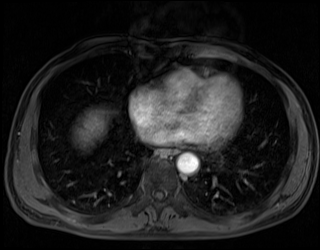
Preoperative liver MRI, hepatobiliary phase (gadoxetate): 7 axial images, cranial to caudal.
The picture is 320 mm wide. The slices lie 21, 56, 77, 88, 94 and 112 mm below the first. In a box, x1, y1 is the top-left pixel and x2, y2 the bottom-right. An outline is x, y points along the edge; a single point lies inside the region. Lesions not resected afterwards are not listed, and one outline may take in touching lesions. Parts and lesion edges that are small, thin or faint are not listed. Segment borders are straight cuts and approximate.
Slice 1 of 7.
Cuts segment 8.
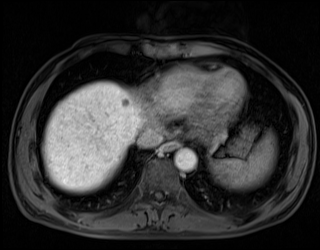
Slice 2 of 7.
Cuts segments 4, 7 and 8.
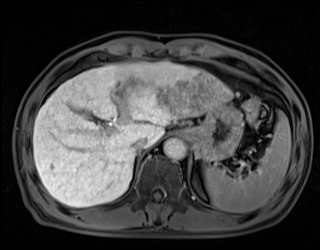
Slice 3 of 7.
Cuts segments 1, 2, 4, 7 and 8. Focal liver lesion at outline 200,72 220,81 229,99 199,114 171,118 157,107 154,94 134,93 128,121 118,124 111,91 119,81 135,76 146,84 172,86, lying in segment 2, partly also segment 4, 120 mm across on this slice, hypointense to the surrounding liver.
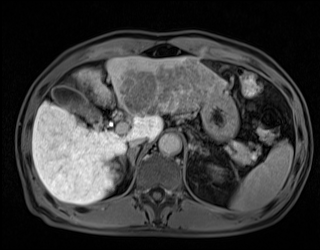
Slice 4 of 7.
Cuts segments 1, 3, 4, 5 and 6. Focal liver lesion at x1=117 y1=58 x2=226 y2=117, lying in segment 3, measuring 108 mm on this slice, hypointense relative to the liver.
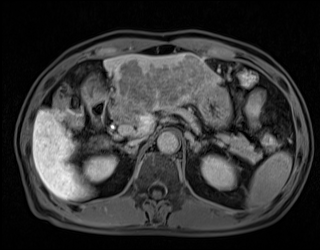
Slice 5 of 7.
Cuts segments 1, 3, 5 and 6. Focal liver lesion at x1=116 y1=54 x2=217 y2=115, in segment 3, 102 mm across on this slice, hypointense relative to the liver.
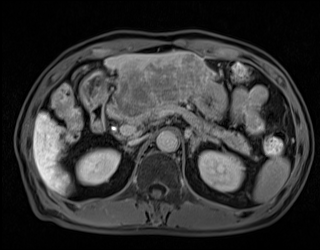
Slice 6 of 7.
Cuts segments 3, 5 and 6. Focal liver lesion at x1=107 y1=53 x2=213 y2=121, lying in segment 3, measuring 112 mm on this slice.
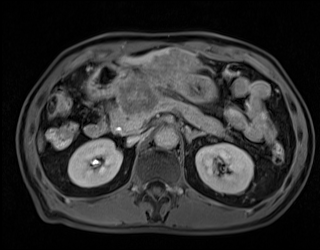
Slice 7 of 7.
Cuts segment 3. Focal liver lesion at outline 170,48 195,56 201,62 200,66 187,73 177,85 167,86 162,91 161,107 139,116 125,112 119,102 123,79 143,66 148,58 166,53, lying in segment 3, 92 mm across on this slice, darker than the surrounding parenchyma.
Overall: focal liver lesion in segment 3, extending into segment 2, up to 126 mm across; later resected. Pathology result on record: hepatocellular carcinoma. Non-tumoral liver on pathology: fibrosis or cirrhosis.